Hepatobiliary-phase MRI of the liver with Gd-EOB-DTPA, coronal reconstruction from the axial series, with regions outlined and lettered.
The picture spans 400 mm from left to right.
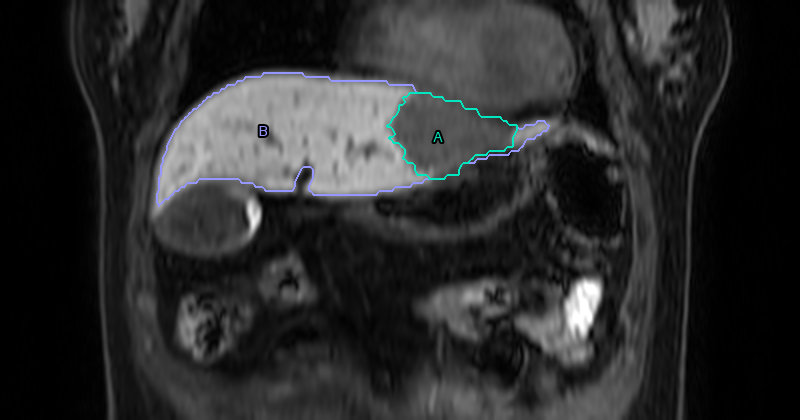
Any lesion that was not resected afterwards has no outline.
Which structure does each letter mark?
A: liver lesion (later resected)
B: liver